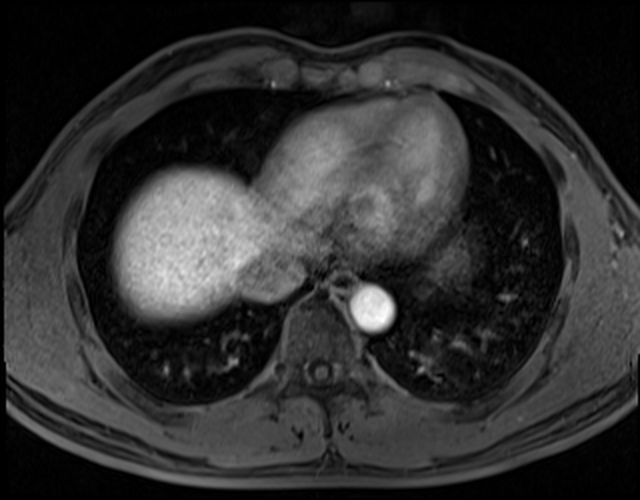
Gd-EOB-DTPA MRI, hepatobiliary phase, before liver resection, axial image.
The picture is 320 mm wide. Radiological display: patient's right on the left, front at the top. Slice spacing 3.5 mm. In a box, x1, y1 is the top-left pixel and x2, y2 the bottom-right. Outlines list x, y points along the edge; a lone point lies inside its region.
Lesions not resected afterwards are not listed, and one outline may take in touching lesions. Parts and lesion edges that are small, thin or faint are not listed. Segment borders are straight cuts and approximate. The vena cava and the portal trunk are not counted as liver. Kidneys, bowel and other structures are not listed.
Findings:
- Liver: x1=120 y1=172 x2=263 y2=315
No resected lesion lies on this slice.